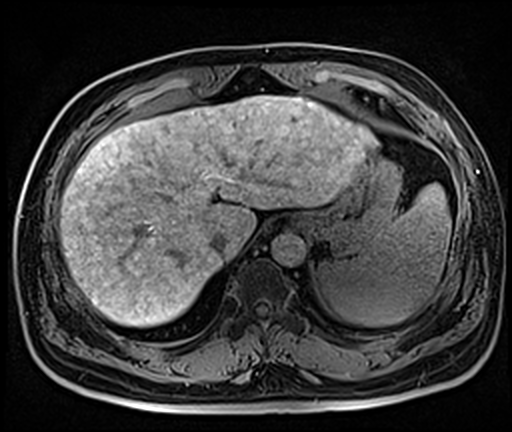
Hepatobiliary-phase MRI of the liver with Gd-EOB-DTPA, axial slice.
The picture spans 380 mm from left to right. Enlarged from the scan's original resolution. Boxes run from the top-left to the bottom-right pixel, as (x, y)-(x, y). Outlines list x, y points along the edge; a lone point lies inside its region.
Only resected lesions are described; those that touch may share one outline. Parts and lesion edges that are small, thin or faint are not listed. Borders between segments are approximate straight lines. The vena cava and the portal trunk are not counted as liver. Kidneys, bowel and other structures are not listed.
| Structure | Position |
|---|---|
| liver | (60, 96)-(373, 325) |
| spleen | outline (432, 184) (441, 188) (445, 200) (447, 237) (441, 269) (431, 291) (419, 305) (391, 323) (366, 323) (342, 315) (322, 293) (318, 268) (324, 262) (351, 262) (365, 256) (416, 203) (422, 190) |
No lesion that was later resected is cut by this slice.